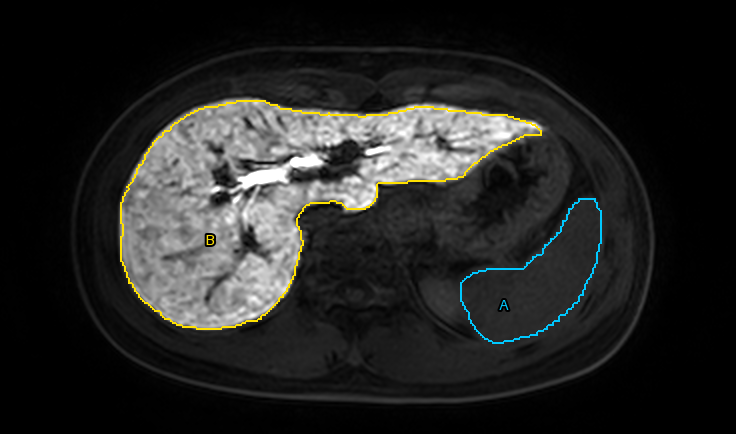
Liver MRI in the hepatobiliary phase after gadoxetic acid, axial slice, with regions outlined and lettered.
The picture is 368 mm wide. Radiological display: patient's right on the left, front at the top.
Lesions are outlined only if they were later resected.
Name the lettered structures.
A: spleen
B: liver